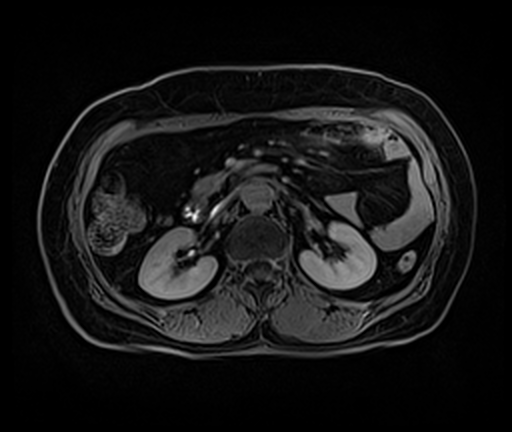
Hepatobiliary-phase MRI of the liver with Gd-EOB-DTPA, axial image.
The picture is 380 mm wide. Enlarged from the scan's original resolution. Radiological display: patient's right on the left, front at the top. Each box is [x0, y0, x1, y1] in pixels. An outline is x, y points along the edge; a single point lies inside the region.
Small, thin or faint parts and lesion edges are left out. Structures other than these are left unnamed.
{"right paraspinal muscle group": "outline 226,288 233,288 234,294 245,294 253,300 253,309 245,308 249,318 245,333 232,333 225,341 190,341 164,329 162,324 170,314 195,316 198,308 221,296", "left paraspinal muscle group": "outline 294,286 325,304 327,307 323,308 323,313 326,316 336,310 361,312 361,325 351,333 335,339 302,339 297,335 280,331 270,319 272,310 266,307 266,300 272,294 287,294"}